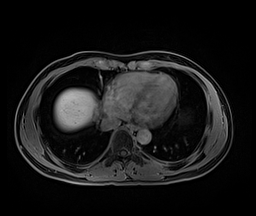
Liver MRI in the hepatobiliary phase after gadoxetic acid, axial image.
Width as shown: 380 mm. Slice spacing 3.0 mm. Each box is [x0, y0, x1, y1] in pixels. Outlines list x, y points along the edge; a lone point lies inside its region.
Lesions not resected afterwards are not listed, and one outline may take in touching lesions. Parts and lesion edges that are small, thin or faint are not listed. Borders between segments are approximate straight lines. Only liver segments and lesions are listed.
S4 occupies outline 72,89 84,90 85,91 89,92 92,95 92,96 94,99 94,101 95,102 95,108 93,110 85,103 84,103 79,98 78,98 74,94 73,94 69,90 71,90. S7 occupies outline 62,126 79,126 78,126 77,127 75,127 74,128 70,128 69,129 68,129 67,128 64,128. S8: outline 66,91 69,91 93,111 91,118 86,123 82,125 60,125 57,121 55,113 56,103 59,97.
This slice passes through no resected lesion.